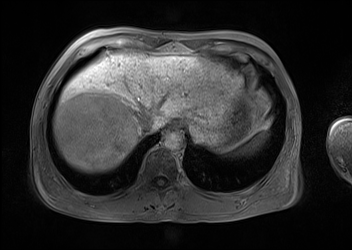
Gd-EOB-DTPA MRI, hepatobiliary phase, before liver resection, axial image.
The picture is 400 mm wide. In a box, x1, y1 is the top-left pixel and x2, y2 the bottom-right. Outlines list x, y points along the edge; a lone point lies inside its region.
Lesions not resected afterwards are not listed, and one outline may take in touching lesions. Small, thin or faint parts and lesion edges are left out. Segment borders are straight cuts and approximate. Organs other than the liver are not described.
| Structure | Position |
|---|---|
| S1 | (160, 119) |
| S2 | (193, 88) |
| S4 | (144, 77) |
| S7 | (93, 129) |
| S8 | (102, 69) |
| hepatic lesion | x1=51 y1=93 x2=135 y2=170; located in S7; longest diameter 95 mm here; darker than the surrounding parenchyma |